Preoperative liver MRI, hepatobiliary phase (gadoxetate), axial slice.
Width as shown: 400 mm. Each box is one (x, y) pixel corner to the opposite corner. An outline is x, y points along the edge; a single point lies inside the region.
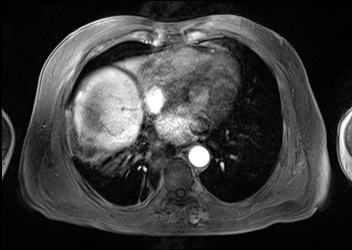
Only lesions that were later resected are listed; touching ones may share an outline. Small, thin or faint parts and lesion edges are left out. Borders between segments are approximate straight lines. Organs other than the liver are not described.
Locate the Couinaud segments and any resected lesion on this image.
Segment VIII lies at (107, 114). The liver lesion occupies (81, 92) to (108, 131), in segment VIII, measuring 49 mm on this slice, hypointense to the surrounding liver.